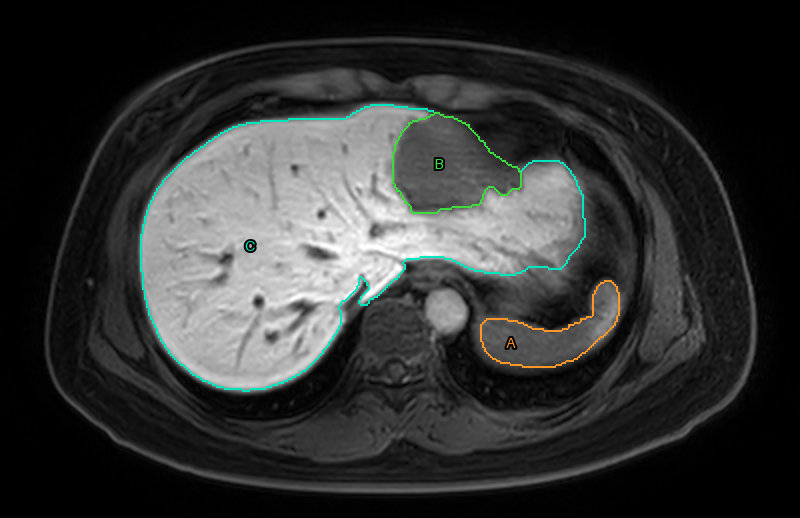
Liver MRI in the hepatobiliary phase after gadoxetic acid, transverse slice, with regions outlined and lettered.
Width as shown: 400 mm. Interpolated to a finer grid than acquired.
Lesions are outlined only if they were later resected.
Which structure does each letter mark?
A: spleen
B: liver lesion (later resected)
C: liver